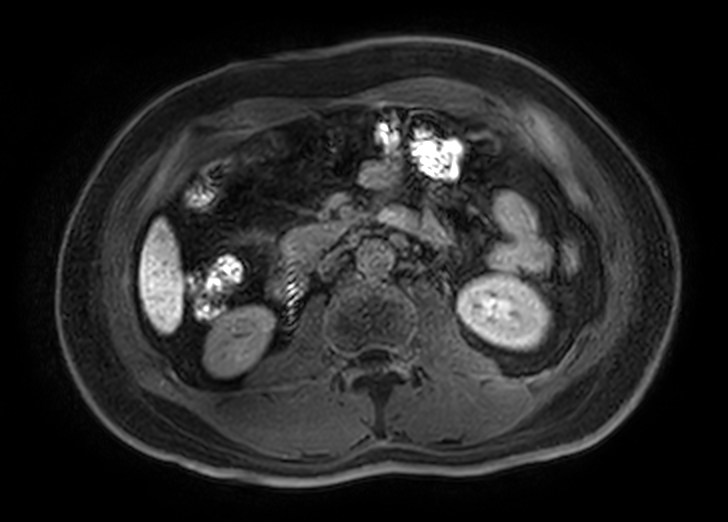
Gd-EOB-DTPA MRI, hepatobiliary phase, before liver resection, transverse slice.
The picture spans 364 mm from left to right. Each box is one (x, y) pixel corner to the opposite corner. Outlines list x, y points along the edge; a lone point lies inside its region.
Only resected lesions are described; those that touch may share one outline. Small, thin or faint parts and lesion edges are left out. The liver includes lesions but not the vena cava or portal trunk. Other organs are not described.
The liver lies at outline 158,220 165,222 173,236 181,276 181,311 171,331 156,327 150,319 140,285 142,250 150,228. The right back muscle group (paraspinal) occupies outline 306,386 319,386 334,396 363,396 369,415 363,424 365,431 351,447 339,453 304,453 294,449 287,455 278,455 252,447 218,427 220,412 244,398 265,398. Left back muscle group (paraspinal): outline 432,380 465,380 474,386 513,382 529,392 531,411 513,427 479,441 464,441 464,434 460,433 453,439 442,437 420,443 401,431 392,431 384,415 384,406 392,394 419,390.